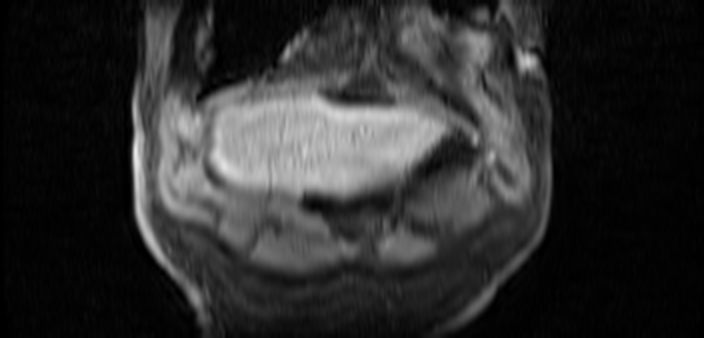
Liver MRI in the hepatobiliary phase after gadoxetic acid, coronal reformatted image.
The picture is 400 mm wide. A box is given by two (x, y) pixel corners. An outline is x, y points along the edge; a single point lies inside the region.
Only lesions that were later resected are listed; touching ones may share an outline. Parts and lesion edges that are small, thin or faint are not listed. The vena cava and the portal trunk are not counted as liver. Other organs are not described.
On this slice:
- Liver: outline (225, 90) (242, 90) (247, 100) (260, 100) (263, 95) (318, 95) (331, 106) (414, 106) (425, 116) (444, 121) (447, 130) (422, 163) (372, 189) (357, 189) (355, 194) (303, 189) (301, 194) (292, 194) (273, 179) (255, 189) (252, 184) (227, 179) (212, 157) (216, 96)